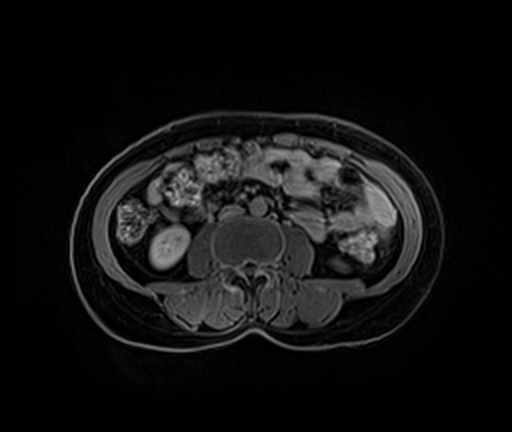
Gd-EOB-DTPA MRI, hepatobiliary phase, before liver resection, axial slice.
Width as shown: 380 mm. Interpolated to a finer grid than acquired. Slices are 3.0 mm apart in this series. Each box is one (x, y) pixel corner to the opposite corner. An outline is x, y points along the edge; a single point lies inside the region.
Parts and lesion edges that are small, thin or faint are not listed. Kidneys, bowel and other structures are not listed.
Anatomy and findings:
- Right paraspinal muscle group: (168, 284) to (243, 327)
- Left paraspinal muscle group: (260, 286) to (341, 325)